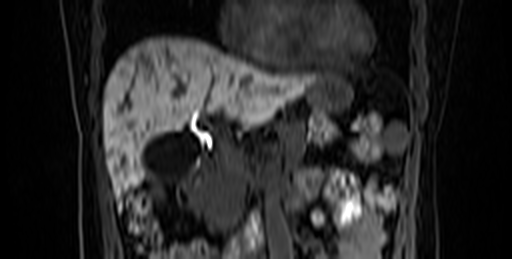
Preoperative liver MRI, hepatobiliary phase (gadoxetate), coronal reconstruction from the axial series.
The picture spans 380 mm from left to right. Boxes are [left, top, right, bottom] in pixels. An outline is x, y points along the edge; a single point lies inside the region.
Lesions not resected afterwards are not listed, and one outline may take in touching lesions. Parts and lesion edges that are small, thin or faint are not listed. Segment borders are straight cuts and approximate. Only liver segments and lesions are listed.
Segment 2 is seen at outline 230,58 237,58 247,66 255,66 265,74 314,74 315,81 307,85 296,98 284,102 272,114 227,114 220,108 230,72. Segment 3 lies at outline 228,115 271,115 271,118 267,118 265,122 255,122 253,126 248,126 246,122 239,123 234,118 228,118. Segment 4 lies at outline 180,37 194,37 197,41 204,41 212,49 226,53 229,58 229,72 219,110 212,114 201,110 195,118 189,118 181,126 178,122 180,87 176,76 180,68. Segment 5 is seen at outline 104,119 176,119 179,130 164,131 162,135 154,135 152,139 148,139 139,157 143,169 139,183 134,188 115,188 106,159. Segment 8 lies at outline 151,37 179,37 179,68 175,75 179,87 179,118 104,118 104,91 116,62 129,49 133,49 141,41 148,41.
No resected lesion lies on this slice.